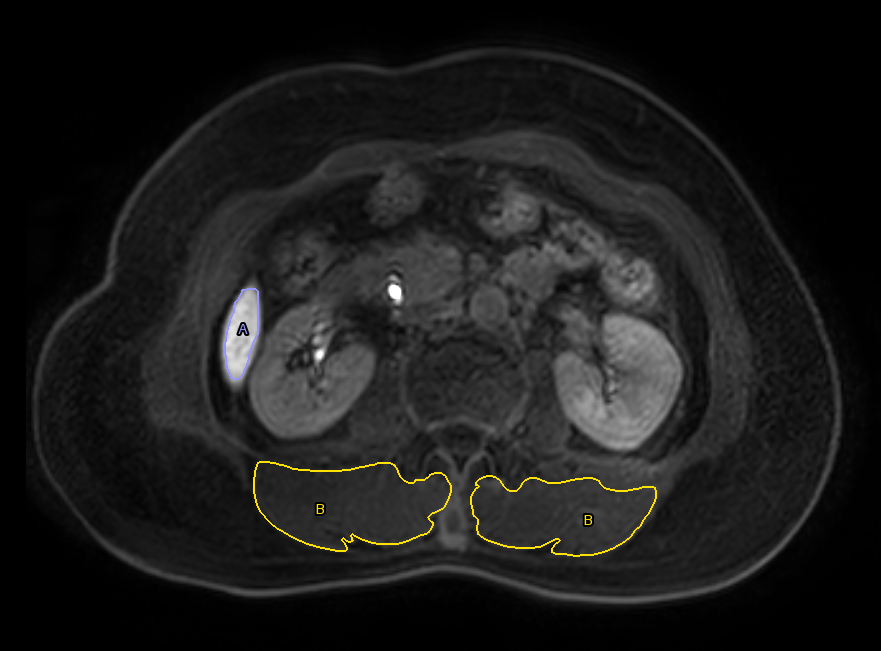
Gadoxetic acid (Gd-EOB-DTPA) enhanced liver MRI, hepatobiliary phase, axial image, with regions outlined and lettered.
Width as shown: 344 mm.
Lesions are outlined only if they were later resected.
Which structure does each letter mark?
A: liver
B: paraspinal muscle group